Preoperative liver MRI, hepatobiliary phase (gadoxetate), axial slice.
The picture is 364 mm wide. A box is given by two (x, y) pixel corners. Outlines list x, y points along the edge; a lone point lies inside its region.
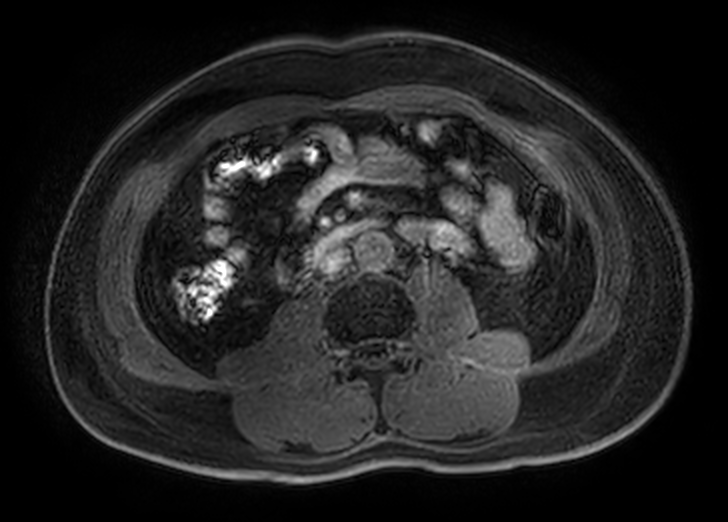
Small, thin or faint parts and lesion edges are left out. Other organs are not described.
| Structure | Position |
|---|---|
| right paraspinal muscle group | (232, 366)-(369, 453) |
| left paraspinal muscle group | (388, 358)-(519, 441) |